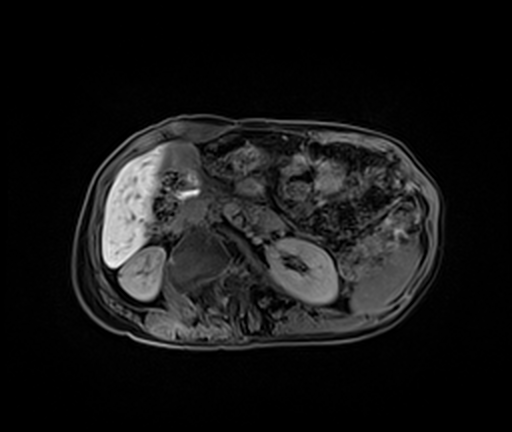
Gadoxetic acid (Gd-EOB-DTPA) enhanced liver MRI, hepatobiliary phase, axial slice.
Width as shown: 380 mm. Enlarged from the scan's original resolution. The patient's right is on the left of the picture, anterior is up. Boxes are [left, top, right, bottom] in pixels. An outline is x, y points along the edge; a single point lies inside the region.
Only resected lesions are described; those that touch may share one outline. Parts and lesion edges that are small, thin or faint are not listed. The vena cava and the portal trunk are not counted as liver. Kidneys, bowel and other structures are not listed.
Findings:
- Liver: outline 156,148 161,148 161,161 155,172 155,187 149,196 149,215 143,222 143,243 119,265 112,267 106,263 102,253 106,202 110,190 126,164
- Spleen: outline 396,246 419,246 421,259 417,269 393,297 369,311 354,311 350,305 354,297 354,268 381,266
- Paraspinal musculature: outline 146,312 171,314 184,328 192,330 200,322 207,322 214,328 225,324 229,328 229,337 213,341 207,337 198,337 195,341 182,341 179,335 175,341 154,339 144,327 and outline 254,306 259,308 261,323 259,324 259,329 256,329 255,331 248,331 248,312 253,312 and outline 292,306 299,306 300,310 307,312 312,318 314,316 323,316 324,318 363,316 365,321 345,331 272,333 274,324 285,322 286,318 272,319 270,316 276,310 287,310
No resected lesion lies on this slice.